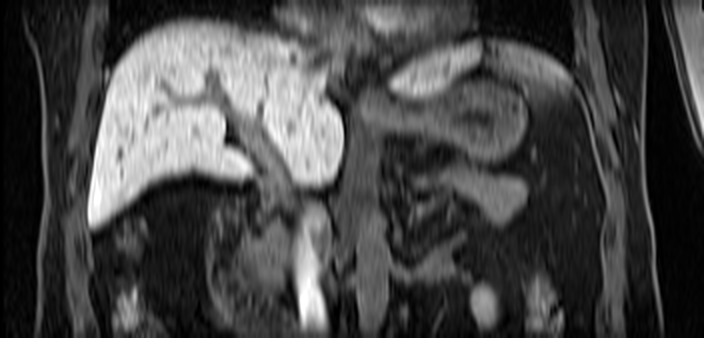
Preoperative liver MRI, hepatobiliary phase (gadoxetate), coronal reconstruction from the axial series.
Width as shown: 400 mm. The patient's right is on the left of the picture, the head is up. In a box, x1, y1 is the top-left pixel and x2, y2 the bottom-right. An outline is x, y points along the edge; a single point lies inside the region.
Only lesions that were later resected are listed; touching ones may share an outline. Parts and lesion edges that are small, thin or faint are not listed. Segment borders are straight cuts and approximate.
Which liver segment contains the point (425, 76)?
Segment II.
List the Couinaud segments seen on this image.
Segments I, II, V and VIII.
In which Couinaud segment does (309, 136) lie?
Segment I.
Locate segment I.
Outline 315,84 323,85 325,98 331,101 341,117 343,146 339,167 330,184 293,184 290,170 276,151 276,143 270,141 270,133 282,112 288,106 294,106 298,96 306,95.